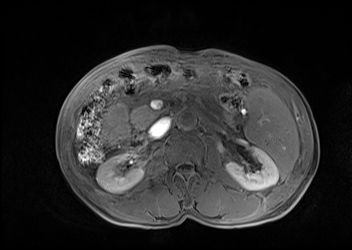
Liver MRI in the hepatobiliary phase after gadoxetic acid, axial image.
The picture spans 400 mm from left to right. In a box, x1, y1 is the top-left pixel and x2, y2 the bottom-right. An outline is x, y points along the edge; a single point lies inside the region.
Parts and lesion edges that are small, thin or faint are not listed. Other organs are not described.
Spleen: outline 257,88 269,89 284,103 293,118 299,137 297,158 287,176 280,182 279,182 280,172 278,164 262,145 253,141 244,131 244,124 249,118 249,112 245,106 245,101 248,94. The right paraspinal musculature lies at outline 157,183 160,186 163,185 167,190 172,185 178,189 179,196 176,201 178,211 176,214 156,217 151,221 139,220 124,214 122,210 115,205 116,199 135,192 144,192. The left paraspinal musculature occupies outline 193,183 201,184 204,188 209,183 211,185 217,183 222,190 247,194 254,198 256,207 250,215 239,219 223,219 221,215 205,215 197,208 198,203 194,202 191,198 190,187.